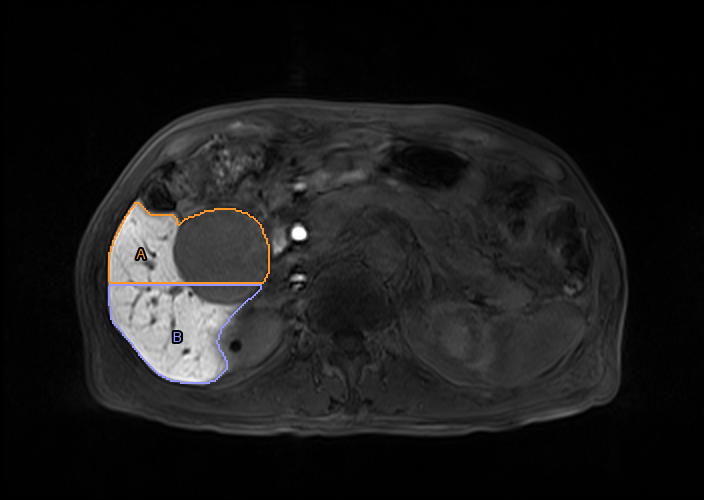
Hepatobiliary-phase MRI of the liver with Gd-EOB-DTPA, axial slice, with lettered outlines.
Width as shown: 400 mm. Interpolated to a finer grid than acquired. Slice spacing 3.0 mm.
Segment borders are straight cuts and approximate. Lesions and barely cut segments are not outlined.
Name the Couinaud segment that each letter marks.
A: segment V (right anterior section, inferior)
B: segment VI (right posterior section, inferior)